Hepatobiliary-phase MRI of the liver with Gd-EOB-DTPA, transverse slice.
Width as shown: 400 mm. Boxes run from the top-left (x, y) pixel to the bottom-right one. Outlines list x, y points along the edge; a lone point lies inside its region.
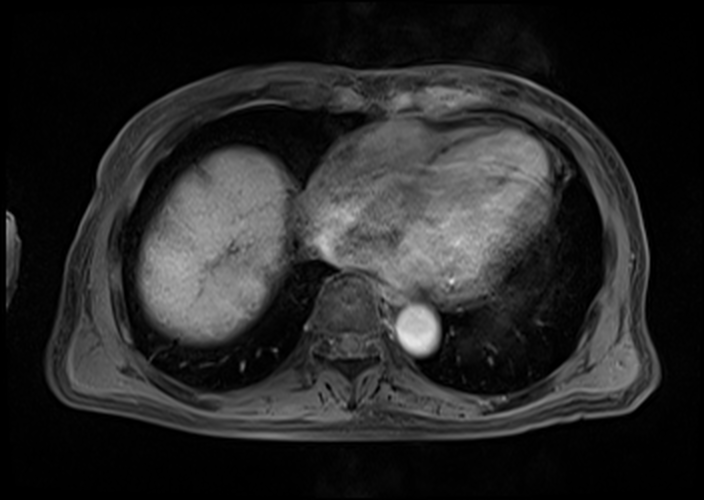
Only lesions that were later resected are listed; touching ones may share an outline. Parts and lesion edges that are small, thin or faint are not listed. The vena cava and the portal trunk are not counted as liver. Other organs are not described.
The liver lies at outline 220,150 263,152 289,188 289,211 285,220 285,239 281,240 281,251 285,254 283,273 269,286 251,317 235,333 210,345 176,337 162,327 146,307 138,280 144,232 164,205 170,188 196,162 215,156.
This slice passes through no resected lesion.